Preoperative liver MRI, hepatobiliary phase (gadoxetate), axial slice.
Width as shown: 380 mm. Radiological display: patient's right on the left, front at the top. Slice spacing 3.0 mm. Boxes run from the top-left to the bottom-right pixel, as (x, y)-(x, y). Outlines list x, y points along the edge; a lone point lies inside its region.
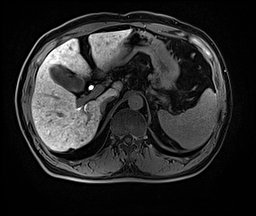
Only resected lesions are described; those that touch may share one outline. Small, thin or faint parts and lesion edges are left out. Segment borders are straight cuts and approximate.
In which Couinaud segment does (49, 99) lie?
Segment V (right anterior section, inferior).
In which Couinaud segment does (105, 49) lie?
Segment III (left lateral section, inferior).
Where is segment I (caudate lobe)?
Outline (115, 83) (119, 83) (121, 85) (120, 89) (118, 91) (118, 93) (116, 95) (113, 95) (112, 96) (107, 97) (103, 100) (100, 101) (99, 97) (102, 94) (103, 94) (108, 89) (111, 88).
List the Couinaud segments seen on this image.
Segments I, III, IV, V and VI.
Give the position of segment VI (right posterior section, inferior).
Outline (95, 109) (99, 109) (99, 118) (96, 130) (90, 140) (76, 148) (69, 147) (65, 150) (52, 149) (43, 141) (39, 135) (34, 121) (34, 120) (40, 120) (53, 116) (70, 115).
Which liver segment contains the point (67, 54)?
Segment IV (left medial section).